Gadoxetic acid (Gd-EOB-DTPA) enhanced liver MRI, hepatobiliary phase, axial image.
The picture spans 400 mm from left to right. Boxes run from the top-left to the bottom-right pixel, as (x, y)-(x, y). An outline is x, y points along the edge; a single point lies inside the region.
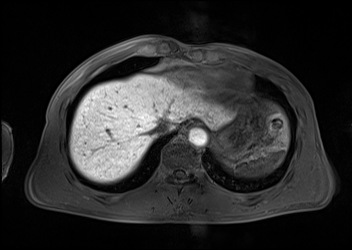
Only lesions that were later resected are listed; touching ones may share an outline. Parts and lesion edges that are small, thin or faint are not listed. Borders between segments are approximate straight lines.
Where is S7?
Outline (144, 135) (149, 135) (151, 137) (154, 136) (150, 145) (128, 172) (109, 182) (95, 181) (83, 174) (77, 168) (71, 156) (70, 149) (72, 148) (119, 141).
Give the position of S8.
Outline (105, 81) (153, 118) (157, 126) (148, 134) (70, 148) (69, 139) (71, 125) (79, 102) (93, 86).
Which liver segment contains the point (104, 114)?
S8.
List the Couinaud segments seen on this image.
S2, S4, S7 and S8.